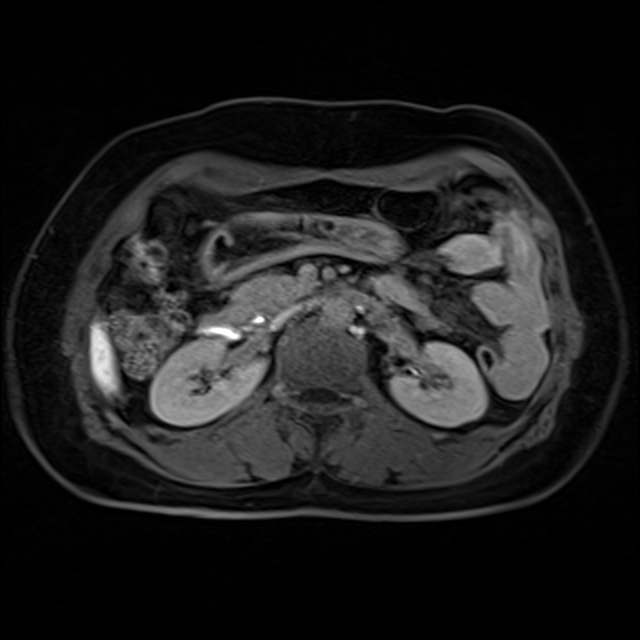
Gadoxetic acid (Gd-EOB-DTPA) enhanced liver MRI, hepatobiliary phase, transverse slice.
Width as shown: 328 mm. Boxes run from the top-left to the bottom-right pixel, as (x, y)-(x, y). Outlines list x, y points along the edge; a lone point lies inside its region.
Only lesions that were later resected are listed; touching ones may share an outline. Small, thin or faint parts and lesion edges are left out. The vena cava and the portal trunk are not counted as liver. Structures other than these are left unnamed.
Findings:
- Liver: outline (92, 322) (95, 322) (109, 336) (115, 350) (117, 379) (119, 380) (119, 391) (115, 395) (104, 393) (94, 383) (90, 373) (90, 328) and point (252, 217)
- Right back muscle group (paraspinal): outline (258, 414) (269, 416) (278, 440) (284, 424) (301, 426) (317, 444) (315, 457) (300, 461) (292, 453) (281, 477) (248, 473) (245, 479) (212, 481) (182, 471) (158, 451) (158, 444) (194, 434) (211, 438) (224, 424)
- Left back muscle group (paraspinal): outline (366, 418) (421, 434) (432, 444) (472, 438) (487, 440) (491, 453) (473, 471) (437, 483) (408, 485) (391, 471) (379, 483) (352, 481) (338, 475) (335, 463) (324, 461) (320, 448) (332, 430) (357, 430)
No resected lesion lies on this slice.